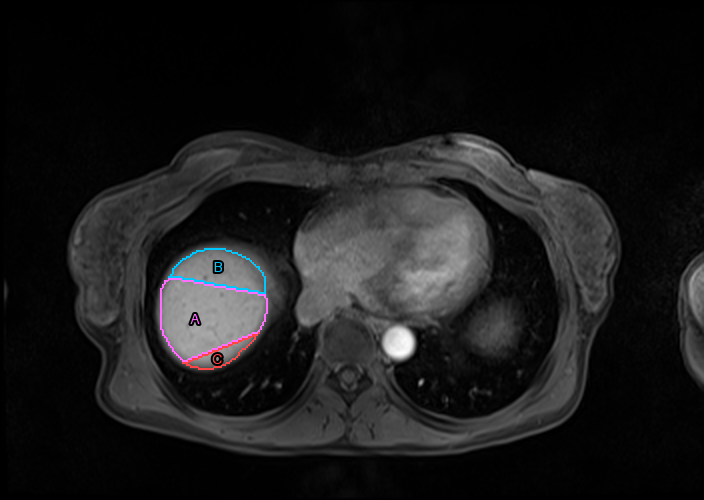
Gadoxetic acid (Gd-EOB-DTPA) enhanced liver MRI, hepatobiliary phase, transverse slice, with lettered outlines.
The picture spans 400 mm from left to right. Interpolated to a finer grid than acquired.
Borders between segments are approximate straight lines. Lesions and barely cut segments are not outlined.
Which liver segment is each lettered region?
A: segment VIII
B: segment IV
C: segment VII